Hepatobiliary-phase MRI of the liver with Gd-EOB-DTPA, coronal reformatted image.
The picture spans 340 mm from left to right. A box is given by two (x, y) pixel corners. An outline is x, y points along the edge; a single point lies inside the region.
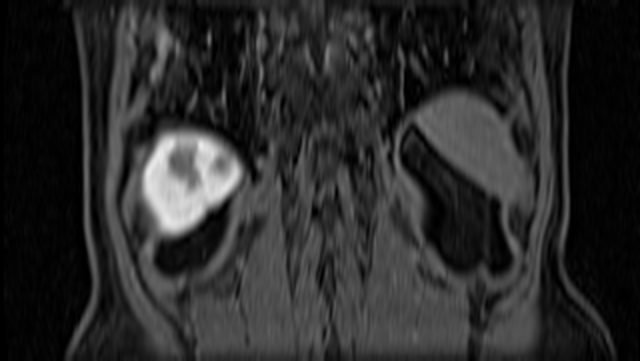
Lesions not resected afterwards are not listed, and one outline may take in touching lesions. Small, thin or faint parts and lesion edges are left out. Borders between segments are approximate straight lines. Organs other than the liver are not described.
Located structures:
- Segment 6: outline (151, 158) (238, 158) (243, 165) (243, 179) (234, 191) (227, 193) (218, 208) (203, 215) (196, 230) (189, 230) (186, 236) (159, 236) (160, 221) (154, 210) (146, 207) (146, 198) (142, 195) (144, 165)
- Segment 7: outline (169, 130) (198, 130) (201, 135) (214, 135) (219, 145) (228, 147) (235, 157) (154, 157) (154, 142) (162, 141)
- Liver lesion 1: outline (175, 141) (199, 142) (195, 162) (201, 170) (201, 184) (196, 191) (185, 191) (186, 181) (184, 179) (175, 179) (172, 185) (168, 184) (166, 179) (168, 153) (172, 150); lying in segment 6 with extension into segment 7; 29 mm across on this slice; hypointense to the surrounding liver
- Liver lesion 2: outline (217, 152) (234, 152) (235, 153) (235, 162) (231, 163) (229, 165) (229, 167) (233, 170) (233, 173) (229, 174) (227, 176) (227, 179) (224, 179) (224, 176) (222, 174) (213, 174) (212, 173) (210, 165) (214, 162) (214, 159); located in segment 6, extending into segment 7; measuring 16 mm on this slice; darker than the surrounding parenchyma